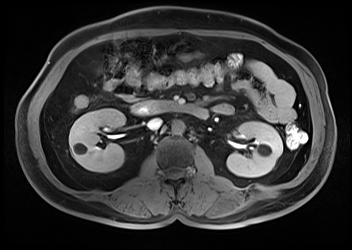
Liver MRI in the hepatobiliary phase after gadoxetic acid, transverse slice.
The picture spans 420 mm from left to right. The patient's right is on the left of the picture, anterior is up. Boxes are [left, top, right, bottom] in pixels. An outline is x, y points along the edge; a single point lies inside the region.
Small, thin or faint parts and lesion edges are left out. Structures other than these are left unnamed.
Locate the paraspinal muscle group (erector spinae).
The right paraspinal muscle group (erector spinae) lies at [113, 183, 173, 217]. Left paraspinal muscle group (erector spinae): [179, 182, 244, 216].